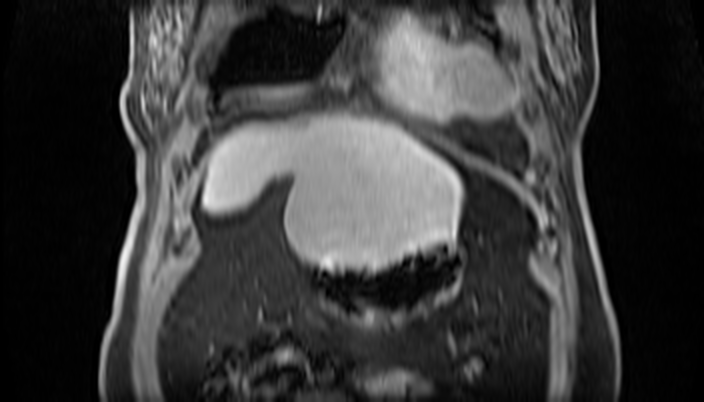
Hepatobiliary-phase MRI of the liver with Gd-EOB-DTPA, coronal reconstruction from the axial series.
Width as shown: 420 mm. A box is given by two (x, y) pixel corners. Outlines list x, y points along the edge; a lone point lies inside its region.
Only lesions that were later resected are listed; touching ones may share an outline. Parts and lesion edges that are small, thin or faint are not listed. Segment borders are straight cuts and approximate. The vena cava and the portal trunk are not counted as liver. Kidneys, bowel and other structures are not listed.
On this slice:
- Liver: outline (312, 116) (361, 116) (389, 131) (403, 131) (462, 176) (455, 244) (413, 250) (386, 265) (299, 260) (284, 229) (294, 175) (269, 180) (259, 199) (239, 205) (234, 215) (206, 214) (206, 162) (226, 131) (248, 121) (286, 126)
No resected lesion lies on this slice.